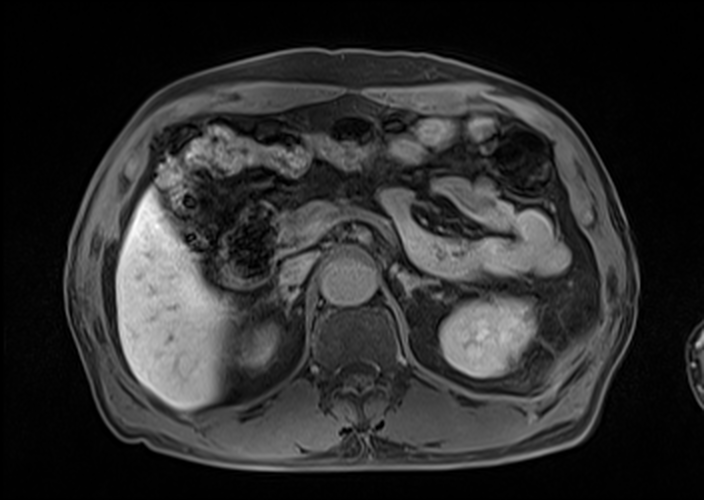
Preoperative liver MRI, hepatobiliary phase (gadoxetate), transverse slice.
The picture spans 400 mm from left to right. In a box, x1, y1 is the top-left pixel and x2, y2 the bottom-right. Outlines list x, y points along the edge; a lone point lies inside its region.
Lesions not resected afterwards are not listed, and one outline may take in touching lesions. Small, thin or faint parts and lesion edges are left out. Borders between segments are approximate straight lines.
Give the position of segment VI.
Outline 216,304 223,306 217,393 203,405 176,407 136,377 122,347 120,328.
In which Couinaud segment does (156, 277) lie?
Segment V.
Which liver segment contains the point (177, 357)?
Segment VI.
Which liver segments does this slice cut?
Segments V and VI.